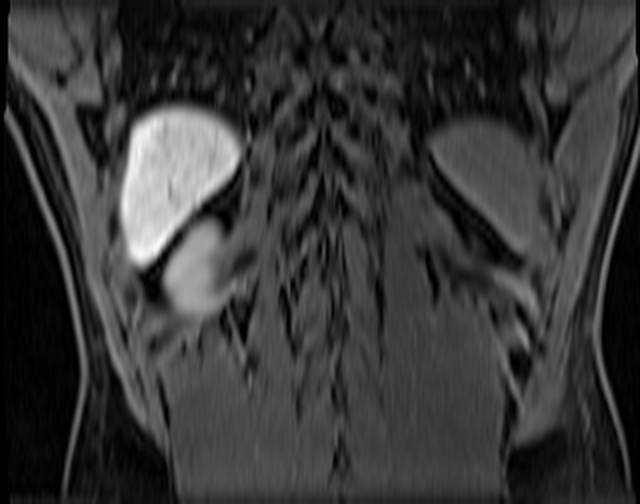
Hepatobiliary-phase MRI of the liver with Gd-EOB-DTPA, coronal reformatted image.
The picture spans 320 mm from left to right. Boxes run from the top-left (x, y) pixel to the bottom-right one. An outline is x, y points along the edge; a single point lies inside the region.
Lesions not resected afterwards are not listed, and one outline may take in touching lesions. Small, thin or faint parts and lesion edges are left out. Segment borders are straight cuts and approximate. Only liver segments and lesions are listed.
Segment 6 lies at outline 124,189 211,189 211,194 187,211 155,257 145,258 141,265 138,258 130,257 128,250 122,222. Segment 7 lies at outline 176,106 179,112 206,112 209,119 218,119 233,134 237,148 233,173 227,174 218,188 124,188 134,127 141,119 150,119 153,112 174,112.
This slice passes through no resected lesion.